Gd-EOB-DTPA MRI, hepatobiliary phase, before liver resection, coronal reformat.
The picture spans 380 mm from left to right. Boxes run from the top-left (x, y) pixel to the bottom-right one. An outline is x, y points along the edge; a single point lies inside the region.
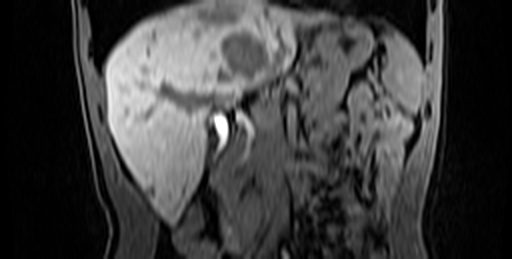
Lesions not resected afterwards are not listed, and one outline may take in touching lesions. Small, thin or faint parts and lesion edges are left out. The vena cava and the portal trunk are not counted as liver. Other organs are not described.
The liver lies at outline 196,0 227,0 229,4 253,0 261,8 286,8 296,12 298,20 323,23 295,25 293,55 278,72 249,80 240,88 223,80 210,92 169,94 188,109 204,105 207,116 201,176 177,221 167,222 116,144 108,120 106,65 116,45 141,20. The spleen lies at (380, 28) to (423, 112). The liver lesion is seen at (198, 0) to (243, 23) and (222, 32) to (267, 76), longest diameter 41 mm here (largest piece), darker than the surrounding parenchyma.